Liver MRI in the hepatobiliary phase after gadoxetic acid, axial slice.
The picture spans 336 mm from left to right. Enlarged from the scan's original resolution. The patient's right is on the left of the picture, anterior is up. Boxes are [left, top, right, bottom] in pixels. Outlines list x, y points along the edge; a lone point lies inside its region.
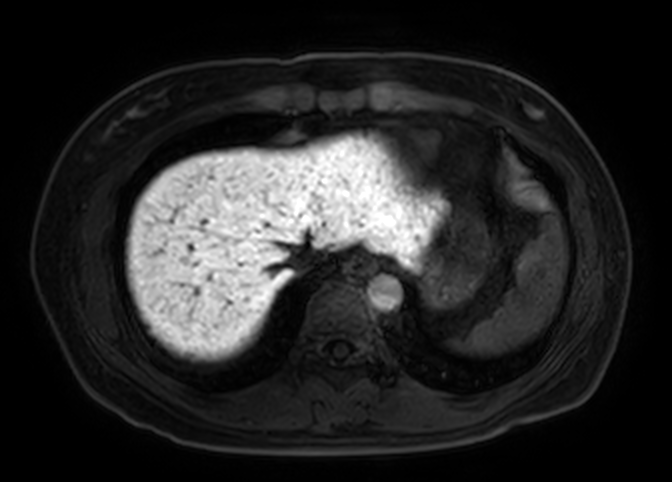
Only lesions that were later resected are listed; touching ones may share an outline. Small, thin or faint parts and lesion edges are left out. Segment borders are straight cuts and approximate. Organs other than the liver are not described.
{"segment II": "[290, 136, 447, 271]", "segment IV": "outline 232,150 289,152 305,226 301,241 278,245 150,189 160,174 188,158", "segment VII": "outline 264,270 287,270 289,277 275,290 251,337 223,357 194,357 172,349 154,333 140,307", "segment VIII": "outline 148,190 265,238 281,246 285,257 263,271 138,305 128,275 128,238 134,210"}